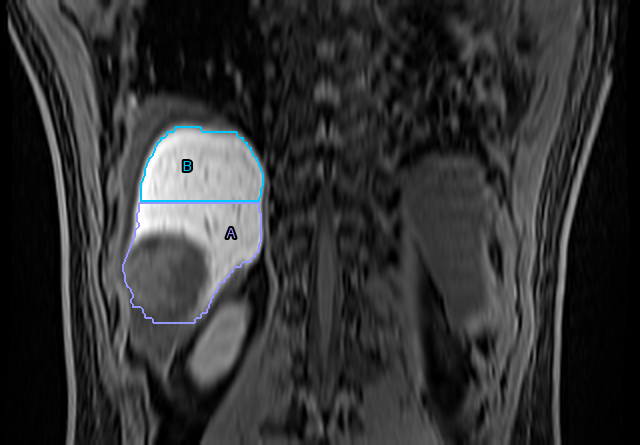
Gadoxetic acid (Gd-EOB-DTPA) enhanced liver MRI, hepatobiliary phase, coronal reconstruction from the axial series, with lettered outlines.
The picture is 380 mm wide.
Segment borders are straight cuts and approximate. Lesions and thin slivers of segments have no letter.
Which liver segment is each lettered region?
A: segment 6
B: segment 7